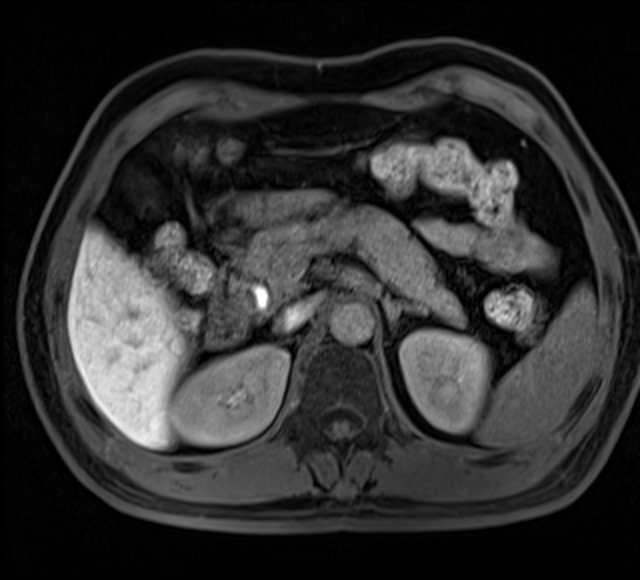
Liver MRI in the hepatobiliary phase after gadoxetic acid, axial image.
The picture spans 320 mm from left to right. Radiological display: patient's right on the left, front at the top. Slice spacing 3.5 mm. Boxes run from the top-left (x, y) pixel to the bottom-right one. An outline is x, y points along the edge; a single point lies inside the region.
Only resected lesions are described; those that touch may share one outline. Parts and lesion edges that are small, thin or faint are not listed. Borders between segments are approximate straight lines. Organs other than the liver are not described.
Segment V is seen at (68, 232) to (179, 373). Segment VI lies at (82, 356) to (177, 447).
This slice passes through no resected lesion.